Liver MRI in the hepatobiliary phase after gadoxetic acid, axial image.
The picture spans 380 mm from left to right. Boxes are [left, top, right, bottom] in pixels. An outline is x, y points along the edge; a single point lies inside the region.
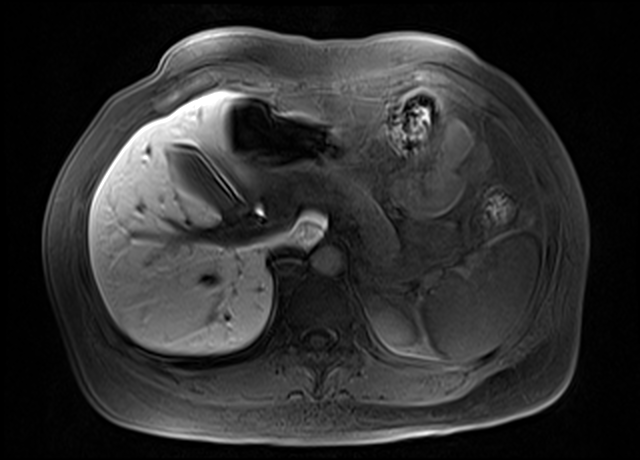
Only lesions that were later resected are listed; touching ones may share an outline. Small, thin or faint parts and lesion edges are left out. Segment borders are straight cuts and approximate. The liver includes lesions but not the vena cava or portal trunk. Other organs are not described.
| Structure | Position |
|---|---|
| liver | [88, 94, 271, 353] and [280, 214, 325, 247] |
| spleen | [424, 234, 537, 359] |